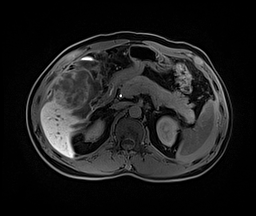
Preoperative liver MRI, hepatobiliary phase (gadoxetate), axial slice.
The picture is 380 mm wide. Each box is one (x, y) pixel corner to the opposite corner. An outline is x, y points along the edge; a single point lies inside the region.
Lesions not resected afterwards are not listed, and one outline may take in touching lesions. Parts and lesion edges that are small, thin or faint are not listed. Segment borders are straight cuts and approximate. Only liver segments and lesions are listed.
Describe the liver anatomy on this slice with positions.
Couinaud segment V lies at (40, 68) to (98, 116). Couinaud segment VI: (41, 116) to (88, 157). The lesion is seen at (53, 70) to (88, 109), in Couinaud segment V, measuring 62 mm on this slice.